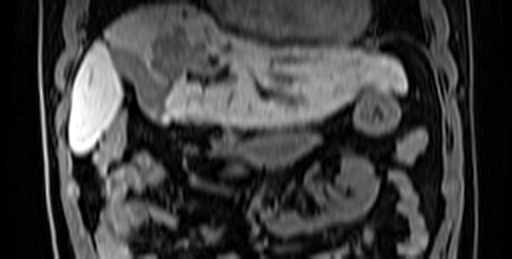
Liver MRI in the hepatobiliary phase after gadoxetic acid, coronal reformat.
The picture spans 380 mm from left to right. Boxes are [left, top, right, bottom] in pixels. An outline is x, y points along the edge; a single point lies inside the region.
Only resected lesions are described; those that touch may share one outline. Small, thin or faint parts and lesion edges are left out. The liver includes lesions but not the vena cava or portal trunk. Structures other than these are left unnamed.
Findings:
- Liver: outline 137,4 186,4 198,16 212,16 220,32 236,32 257,49 385,53 405,69 409,95 371,88 315,124 178,124 162,112 174,82 153,80 131,48 112,48 119,95 125,99 113,106 115,116 97,144 79,153 70,144 68,118 80,61 110,21
- Lesion: outline 159,32 184,32 187,43 193,49 205,49 211,55 200,56 200,64 188,64 178,80 165,80 150,67 152,41 158,39; 46 mm across on this slice